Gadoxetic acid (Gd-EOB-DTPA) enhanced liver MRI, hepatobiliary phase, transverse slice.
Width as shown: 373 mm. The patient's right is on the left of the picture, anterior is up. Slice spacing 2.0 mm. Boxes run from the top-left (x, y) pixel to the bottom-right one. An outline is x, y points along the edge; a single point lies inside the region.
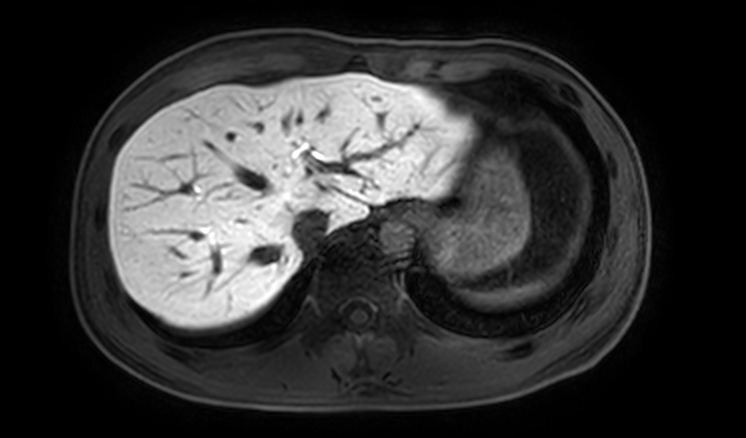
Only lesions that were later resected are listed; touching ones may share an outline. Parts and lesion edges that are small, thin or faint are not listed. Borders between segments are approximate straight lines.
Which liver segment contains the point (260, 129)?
Segment IV (left medial section).
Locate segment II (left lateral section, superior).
Outline 346,72 377,76 396,86 423,86 443,92 447,107 454,114 475,120 475,139 467,156 467,169 461,185 451,195 439,201 396,197 372,205 333,185 314,189 296,78 331,78.
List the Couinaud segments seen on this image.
Segments I, II, IV, VII and VIII.
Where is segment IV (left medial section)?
Outline 288,78 295,78 297,84 311,164 313,193 305,211 156,113 202,86 228,82 265,86.
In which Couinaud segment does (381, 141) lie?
Segment II (left lateral section, superior).